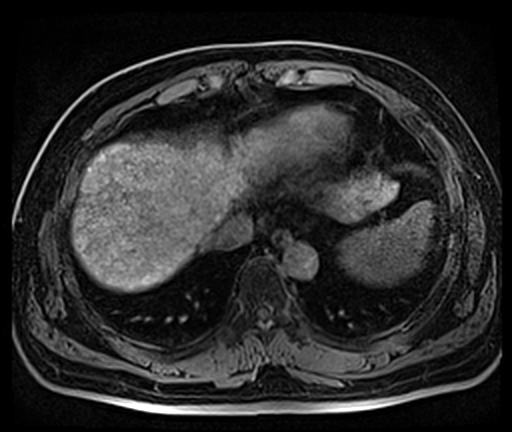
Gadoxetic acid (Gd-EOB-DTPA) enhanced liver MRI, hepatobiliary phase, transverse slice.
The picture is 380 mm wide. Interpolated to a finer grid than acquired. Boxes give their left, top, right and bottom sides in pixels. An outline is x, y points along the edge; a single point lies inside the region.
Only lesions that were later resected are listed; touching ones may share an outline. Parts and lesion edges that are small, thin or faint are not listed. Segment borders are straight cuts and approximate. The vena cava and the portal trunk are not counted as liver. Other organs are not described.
The liver is seen at left=72, top=132, right=271, bottom=291 and left=330, top=176, right=393, bottom=217. Spleen: left=340, top=204, right=431, bottom=279.
No lesion that was later resected is cut by this slice.